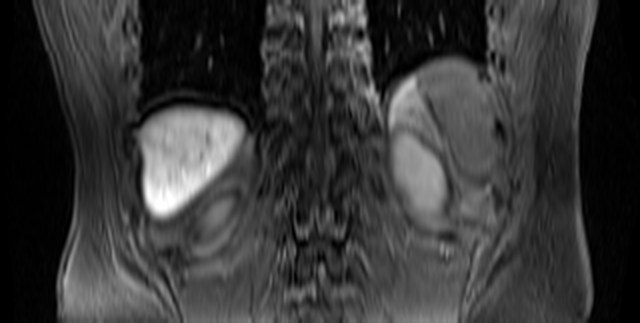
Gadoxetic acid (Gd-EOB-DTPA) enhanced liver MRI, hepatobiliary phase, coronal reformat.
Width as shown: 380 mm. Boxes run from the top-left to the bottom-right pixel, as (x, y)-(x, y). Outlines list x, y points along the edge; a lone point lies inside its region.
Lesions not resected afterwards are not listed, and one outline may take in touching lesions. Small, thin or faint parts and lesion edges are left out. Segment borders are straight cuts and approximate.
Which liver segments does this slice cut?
Couinaud segment VI.
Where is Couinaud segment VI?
Outline (169, 113) (216, 113) (219, 118) (232, 118) (241, 131) (227, 162) (213, 178) (209, 178) (176, 209) (171, 209) (168, 214) (157, 214) (150, 208) (144, 193) (142, 134) (155, 118) (166, 118).
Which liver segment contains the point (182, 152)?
Couinaud segment VI.